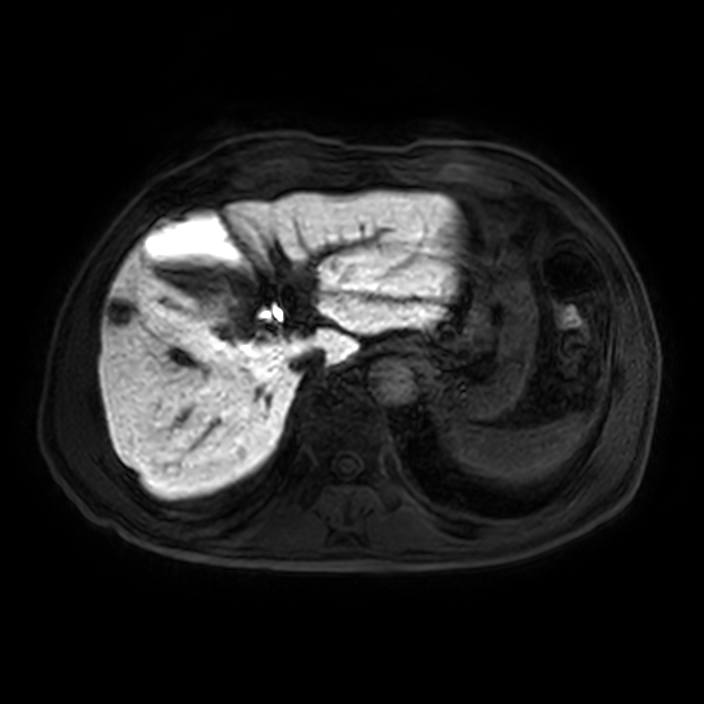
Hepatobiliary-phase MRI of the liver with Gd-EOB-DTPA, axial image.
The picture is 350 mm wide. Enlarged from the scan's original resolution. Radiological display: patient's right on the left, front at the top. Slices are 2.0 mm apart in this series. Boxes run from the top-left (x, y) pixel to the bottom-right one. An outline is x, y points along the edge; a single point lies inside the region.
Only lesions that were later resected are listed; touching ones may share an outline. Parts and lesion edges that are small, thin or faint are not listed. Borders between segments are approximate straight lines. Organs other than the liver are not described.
{"segment I": "(336, 345)", "segment III": "(383, 261)", "segment IV": "(255, 221)", "segment V": "(150, 335)", "segment VI": "(189, 436)", "liver lesion": "(106, 296) to (137, 327); in segment V; longest diameter 16 mm here; darker than the surrounding parenchyma"}